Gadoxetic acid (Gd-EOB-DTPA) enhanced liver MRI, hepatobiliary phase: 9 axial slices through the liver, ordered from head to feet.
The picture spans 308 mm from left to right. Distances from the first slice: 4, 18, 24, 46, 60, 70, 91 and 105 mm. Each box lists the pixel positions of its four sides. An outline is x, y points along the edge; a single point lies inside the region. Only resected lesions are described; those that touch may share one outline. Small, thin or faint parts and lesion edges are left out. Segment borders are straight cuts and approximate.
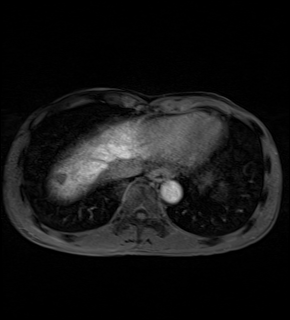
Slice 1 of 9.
Cuts segments II, IV and VIII. Liver lesion 1 at left=53, top=172, right=66, bottom=184, located in segment VIII, 16 mm across on this slice, hypointense to the surrounding liver.
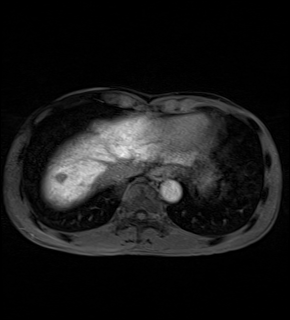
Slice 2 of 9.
Cuts segments II, IV, VII and VIII. Liver lesion 1 at left=55, top=172, right=67, bottom=184, located in segment VIII, measuring 14 mm on this slice, hypointense relative to the liver.
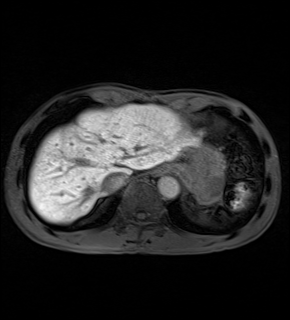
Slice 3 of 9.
Cuts segments I, II, IV, VII and VIII.
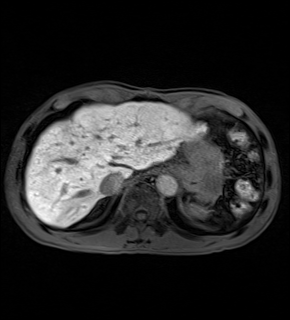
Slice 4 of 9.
Cuts segments I, II, IV, VII and VIII.
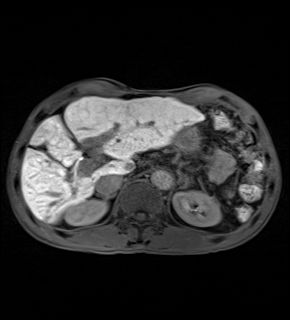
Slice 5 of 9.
Cuts segments I, III, IV, VII and VIII. Liver lesion 2 at left=122, top=161, right=135, bottom=170, lying in segment I, 15 mm across on this slice, hypointense to the surrounding liver.
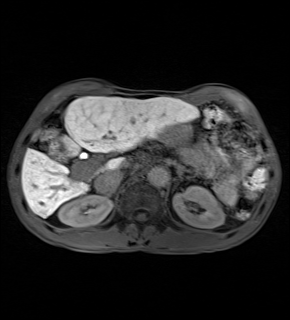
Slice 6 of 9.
Cuts segments I, III, IV, V and VI.
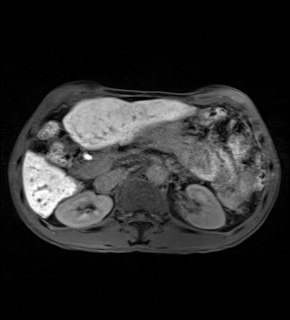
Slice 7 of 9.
Cuts segments III, V and VI.
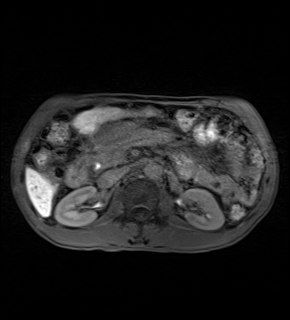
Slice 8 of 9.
Cuts the liver.
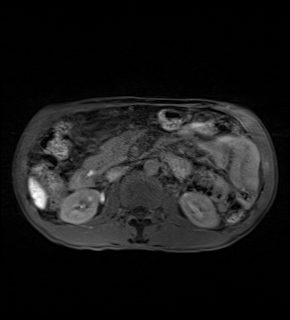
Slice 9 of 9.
Cuts the liver.
Summary: liver lesion 1 in segment VIII, up to 16 mm across; liver lesion 2 in segment I, up to 15 mm across; later resected.